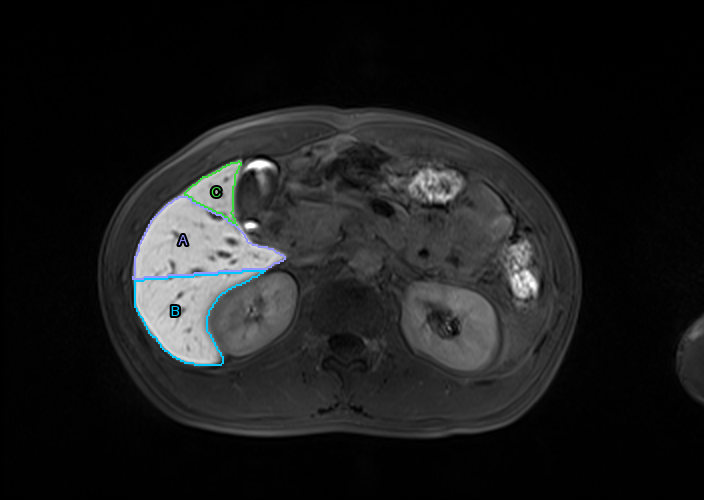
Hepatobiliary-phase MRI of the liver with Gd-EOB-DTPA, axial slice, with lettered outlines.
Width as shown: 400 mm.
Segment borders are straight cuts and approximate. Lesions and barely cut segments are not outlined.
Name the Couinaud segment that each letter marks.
A: segment 5
B: segment 6
C: segment 4